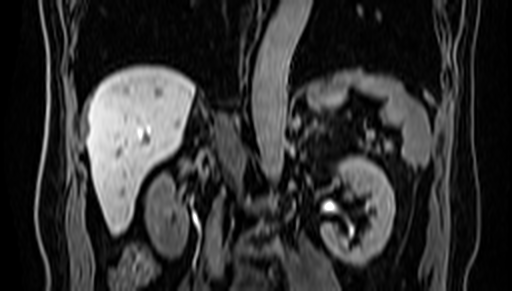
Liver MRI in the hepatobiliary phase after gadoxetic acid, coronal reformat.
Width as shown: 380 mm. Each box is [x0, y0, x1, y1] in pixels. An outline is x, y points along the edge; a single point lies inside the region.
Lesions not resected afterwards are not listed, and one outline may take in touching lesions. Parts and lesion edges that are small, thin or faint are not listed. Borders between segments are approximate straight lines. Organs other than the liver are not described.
Segment VI lies at outline 90,109 187,109 177,148 160,161 156,161 143,174 135,195 133,213 125,229 121,229 119,233 112,233 104,217 92,176 92,162 88,152. Segment VII: outline 132,65 161,65 163,69 173,69 175,73 187,77 193,86 189,107 90,108 98,86 106,77 110,77 112,73 120,73 122,69 130,69.
No resected lesion lies on this slice.